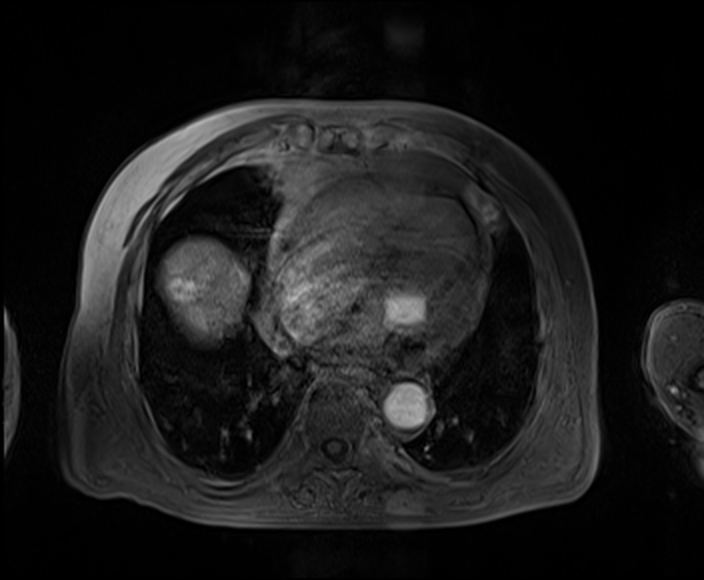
Gadoxetic acid (Gd-EOB-DTPA) enhanced liver MRI, hepatobiliary phase, axial slice.
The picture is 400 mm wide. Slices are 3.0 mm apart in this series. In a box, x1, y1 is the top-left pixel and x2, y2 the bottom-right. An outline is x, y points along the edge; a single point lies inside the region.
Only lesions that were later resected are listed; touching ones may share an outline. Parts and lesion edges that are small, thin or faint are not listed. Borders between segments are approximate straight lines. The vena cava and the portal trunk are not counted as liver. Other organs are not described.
The liver lies at x1=162 y1=238 x2=247 y2=335. The hepatic lesion is seen at x1=164 y1=238 x2=245 y2=335, in S8, longest diameter 57 mm here.